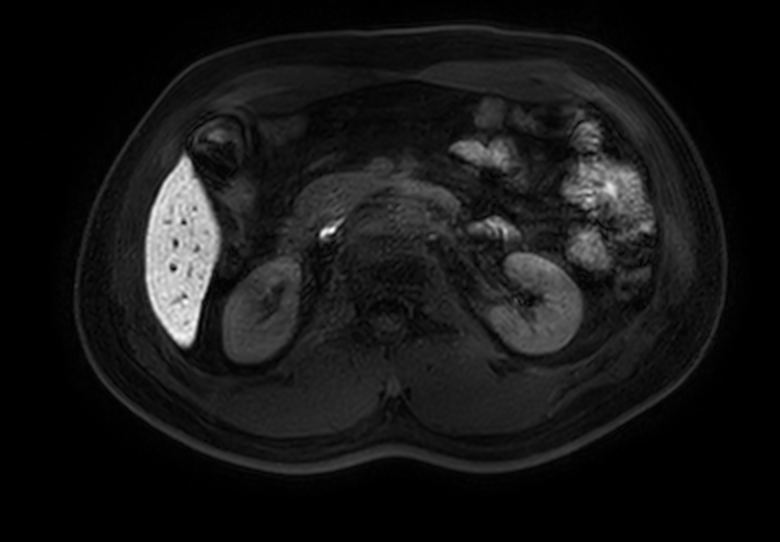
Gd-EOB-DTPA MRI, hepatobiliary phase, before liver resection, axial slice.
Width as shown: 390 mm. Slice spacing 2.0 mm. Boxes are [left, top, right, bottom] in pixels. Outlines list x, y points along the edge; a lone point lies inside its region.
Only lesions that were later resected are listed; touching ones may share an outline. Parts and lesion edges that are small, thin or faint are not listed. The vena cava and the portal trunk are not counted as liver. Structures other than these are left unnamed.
The liver occupies outline 178,158 189,160 189,171 199,178 217,224 213,267 199,302 197,331 189,351 182,351 160,327 150,307 144,277 150,214 160,182. Right back muscle group (paraspinal): outline 326,352 373,352 385,358 389,366 385,395 380,395 375,407 347,427 305,435 252,435 224,417 232,394 293,382. The left back muscle group (paraspinal) lies at outline 422,338 463,342 479,354 498,378 504,374 545,378 555,384 557,397 539,419 523,429 444,431 424,419 402,383 402,350.
No resected lesion lies on this slice.